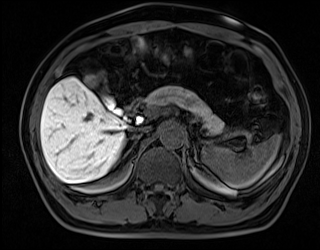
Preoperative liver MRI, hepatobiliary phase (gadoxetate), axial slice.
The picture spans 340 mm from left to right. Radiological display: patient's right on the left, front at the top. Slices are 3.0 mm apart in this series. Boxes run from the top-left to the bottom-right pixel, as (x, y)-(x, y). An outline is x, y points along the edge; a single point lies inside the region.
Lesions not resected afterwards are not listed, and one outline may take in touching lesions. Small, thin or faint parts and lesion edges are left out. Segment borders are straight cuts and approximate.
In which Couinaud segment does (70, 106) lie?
Segment 5.
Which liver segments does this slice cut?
Segments 5 and 6.
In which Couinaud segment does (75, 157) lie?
Segment 6.
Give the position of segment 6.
Outline (116, 131) (122, 131) (125, 134) (125, 144) (121, 152) (108, 171) (90, 181) (75, 184) (63, 182) (51, 170) (42, 150) (40, 132).